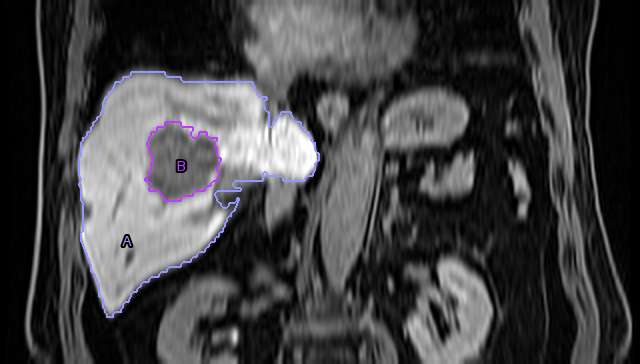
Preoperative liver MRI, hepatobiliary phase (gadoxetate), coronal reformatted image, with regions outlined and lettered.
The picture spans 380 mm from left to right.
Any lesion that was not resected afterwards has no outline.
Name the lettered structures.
A: liver
B: lesion (later resected)